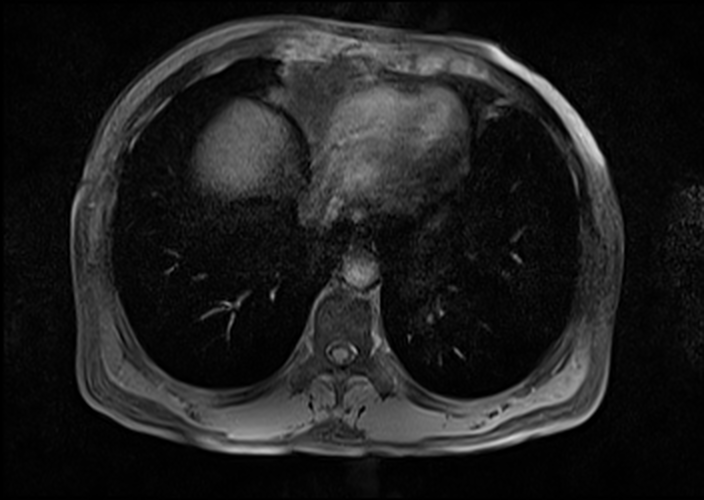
Liver MRI in the hepatobiliary phase after gadoxetic acid, axial image.
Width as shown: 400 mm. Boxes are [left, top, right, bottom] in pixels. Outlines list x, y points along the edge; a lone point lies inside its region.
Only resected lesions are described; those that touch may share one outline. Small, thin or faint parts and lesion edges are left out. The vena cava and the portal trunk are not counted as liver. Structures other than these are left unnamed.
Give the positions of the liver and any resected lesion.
Liver: outline 236,102 251,104 283,124 297,150 297,165 291,177 251,191 214,189 198,177 196,154 202,140 212,124.
No lesion that was later resected is cut by this slice.